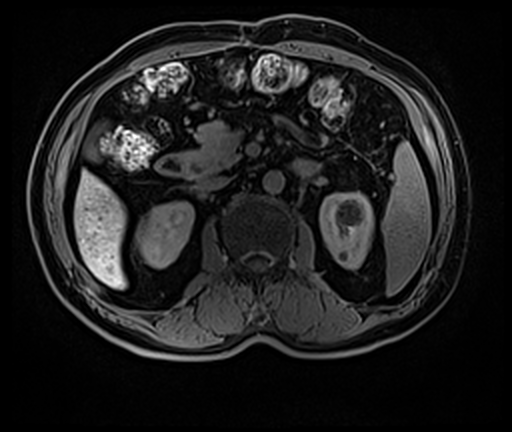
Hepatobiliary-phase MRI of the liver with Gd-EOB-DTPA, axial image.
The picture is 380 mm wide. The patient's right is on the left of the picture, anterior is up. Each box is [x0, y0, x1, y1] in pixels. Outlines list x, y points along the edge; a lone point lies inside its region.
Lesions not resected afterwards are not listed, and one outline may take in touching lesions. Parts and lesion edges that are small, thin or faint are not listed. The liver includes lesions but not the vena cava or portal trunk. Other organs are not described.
The liver occupies outline 84,170 97,178 117,198 125,216 119,240 119,269 125,282 121,289 112,287 96,277 80,253 78,234 74,225 74,204. Spleen: outline 402,146 411,148 425,187 431,196 431,227 427,232 427,245 423,255 413,271 395,291 388,291 388,256 384,222 396,185 396,154. Right back muscle group (paraspinal): outline 220,282 232,288 247,286 251,290 251,301 243,312 243,329 239,333 224,333 221,343 180,343 162,337 154,329 154,322 158,318 191,306 202,292. The left back muscle group (paraspinal) is seen at outline 286,276 295,276 298,282 308,288 313,288 320,294 353,308 361,321 349,333 329,341 302,339 301,333 282,329 272,308 264,301 264,288 268,284 283,282.